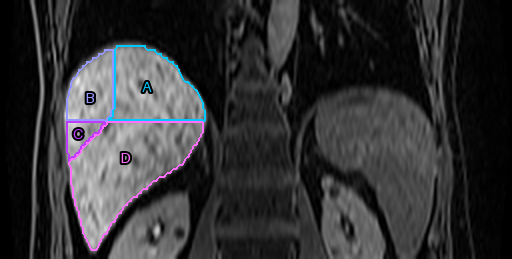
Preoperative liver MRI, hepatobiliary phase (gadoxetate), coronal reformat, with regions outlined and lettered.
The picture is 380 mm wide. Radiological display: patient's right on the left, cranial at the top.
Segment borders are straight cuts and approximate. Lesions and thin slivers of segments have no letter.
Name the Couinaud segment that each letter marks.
A: segment 7
B: segment 8
C: segment 5
D: segment 6